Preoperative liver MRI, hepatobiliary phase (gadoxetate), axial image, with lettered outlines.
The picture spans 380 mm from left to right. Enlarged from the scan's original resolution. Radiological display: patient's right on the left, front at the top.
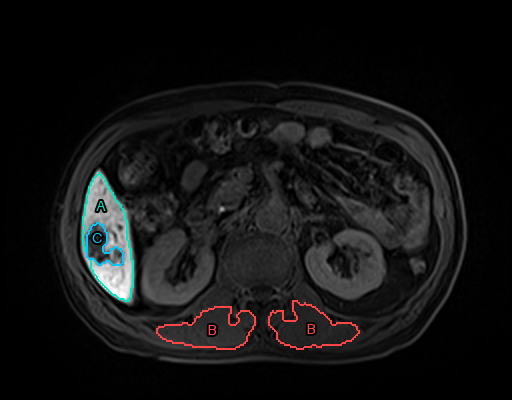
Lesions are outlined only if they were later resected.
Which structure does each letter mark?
A: liver
B: paraspinal muscle group (erector spinae)
C: hepatic lesion (later resected)